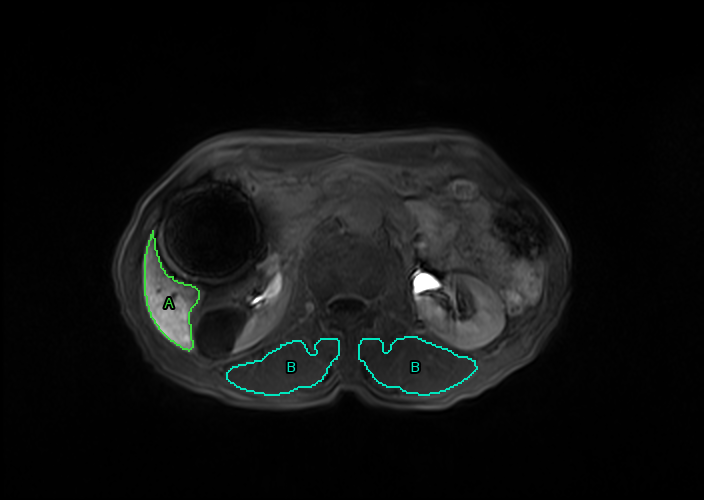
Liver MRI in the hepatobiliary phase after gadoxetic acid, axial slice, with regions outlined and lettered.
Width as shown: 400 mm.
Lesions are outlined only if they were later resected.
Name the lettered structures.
A: liver
B: paraspinal musculature